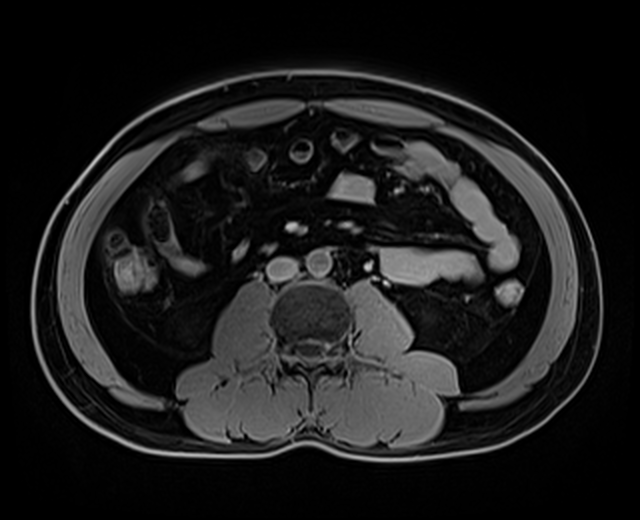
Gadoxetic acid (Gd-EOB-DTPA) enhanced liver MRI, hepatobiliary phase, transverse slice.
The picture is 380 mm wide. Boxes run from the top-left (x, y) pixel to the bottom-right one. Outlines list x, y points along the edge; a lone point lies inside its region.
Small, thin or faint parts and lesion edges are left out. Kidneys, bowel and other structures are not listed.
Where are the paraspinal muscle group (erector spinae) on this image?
Right paraspinal muscle group (erector spinae): (186, 372) to (303, 439). The left paraspinal muscle group (erector spinae) occupies (320, 374) to (441, 445).